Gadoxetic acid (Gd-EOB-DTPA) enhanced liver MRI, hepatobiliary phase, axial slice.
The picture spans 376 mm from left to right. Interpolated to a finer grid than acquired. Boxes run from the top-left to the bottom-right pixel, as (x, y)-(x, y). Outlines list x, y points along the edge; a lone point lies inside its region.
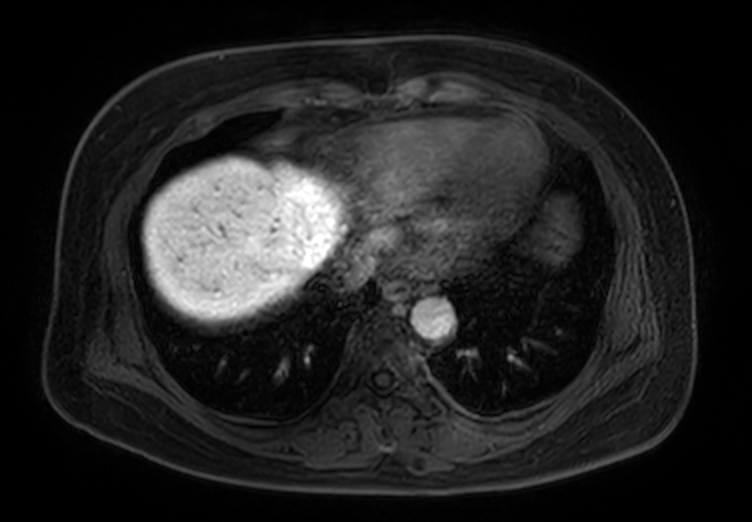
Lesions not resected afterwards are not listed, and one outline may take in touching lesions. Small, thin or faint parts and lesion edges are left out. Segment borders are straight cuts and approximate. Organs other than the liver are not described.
Anatomy and findings:
- Segment 4: outline (228, 158) (249, 160) (264, 168) (289, 164) (321, 182) (337, 204) (339, 229) (331, 247) (322, 253) (310, 245) (244, 181)
- Segment 7: outline (154, 278) (285, 278) (299, 281) (291, 291) (245, 315) (231, 319) (202, 319) (170, 303) (158, 289)
- Segment 8: outline (218, 160) (227, 160) (286, 224) (323, 254) (321, 261) (301, 279) (152, 275) (144, 243) (150, 204) (176, 178)